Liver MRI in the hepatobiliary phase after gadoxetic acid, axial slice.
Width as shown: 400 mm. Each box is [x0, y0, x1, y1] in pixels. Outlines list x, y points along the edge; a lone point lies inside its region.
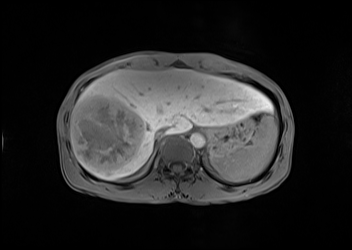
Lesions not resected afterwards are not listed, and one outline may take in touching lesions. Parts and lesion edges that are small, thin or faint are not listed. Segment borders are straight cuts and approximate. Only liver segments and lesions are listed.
{"segment I": "outline 177,116 181,116 186,118 192,125 191,128 184,133 166,134 164,136 160,136 162,133 168,129 169,121 172,118", "segment II": "outline 200,72 210,74 213,77 229,79 239,84 244,83 250,86 271,102 273,107 272,113 262,110 259,112 254,112 235,122 221,125 200,125 190,121 184,116 178,115", "segment IV": "outline 122,69 136,71 191,69 198,71 199,73 179,113 169,120 117,71 117,70", "segment VII": "outline 85,92 90,93 105,102 127,112 156,129 154,132 152,149 143,165 125,176 114,179 105,179 96,176 80,164 72,149 71,112 81,94", "segment VIII": "outline 114,71 116,71 168,120 167,125 155,128 154,126 127,111 105,101 90,92 86,92 86,88 94,81", "liver lesion": "outline 96,94 104,94 119,99 137,114 143,123 142,136 136,152 123,163 117,165 114,173 104,172 100,167 89,164 77,153 73,145 76,109 82,100; located in segment VII; 93 mm across on this slice; hypointense relative to the liver"}